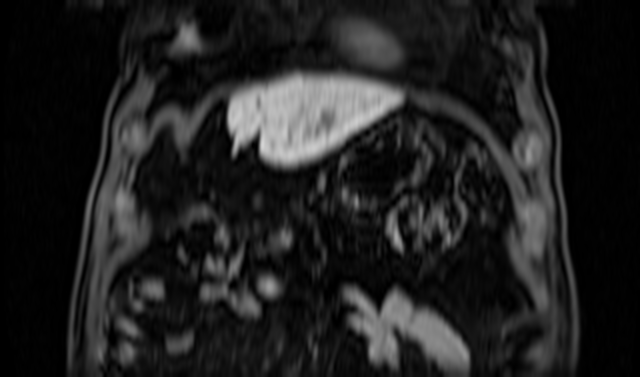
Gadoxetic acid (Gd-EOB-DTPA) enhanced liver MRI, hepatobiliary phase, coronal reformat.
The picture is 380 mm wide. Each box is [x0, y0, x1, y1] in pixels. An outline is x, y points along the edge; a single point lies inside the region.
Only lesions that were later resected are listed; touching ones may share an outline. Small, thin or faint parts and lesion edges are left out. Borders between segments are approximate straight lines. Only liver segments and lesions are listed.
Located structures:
- S2: outline 313,71 366,71 369,77 390,77 403,95 401,104 396,111 389,111 380,123 277,123 276,119 282,118 296,104 304,92 304,77 310,77
- S3: outline 275,123 373,124 373,128 365,129 363,134 355,134 330,158 321,158 318,164 307,164 304,170 271,170 258,157 256,136 260,134 261,124
- S4: outline 291,71 300,71 303,77 303,92 295,104 274,123 261,123 255,140 239,146 237,157 231,158 232,136 228,134 224,113 236,83 288,77
No resected lesion lies on this slice.